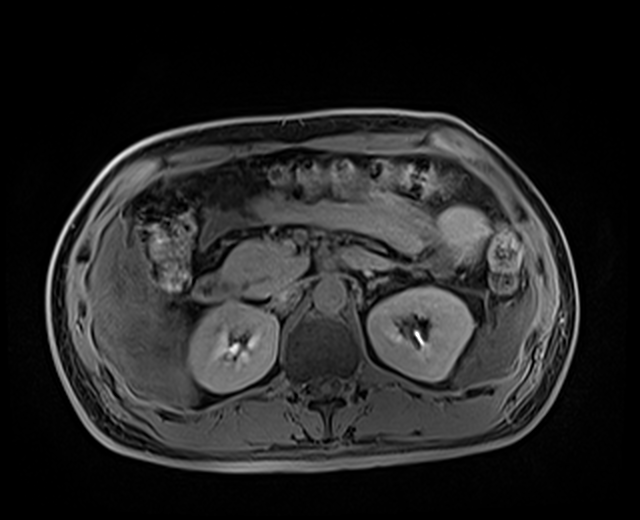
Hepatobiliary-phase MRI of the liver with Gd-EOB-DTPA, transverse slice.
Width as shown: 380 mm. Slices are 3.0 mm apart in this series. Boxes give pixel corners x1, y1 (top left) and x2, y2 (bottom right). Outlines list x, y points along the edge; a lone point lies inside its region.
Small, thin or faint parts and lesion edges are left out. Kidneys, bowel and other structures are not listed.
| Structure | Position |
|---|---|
| right back muscle group (paraspinal) | x1=160 y1=400 x2=321 y2=449 |
| left back muscle group (paraspinal) | x1=336 y1=390 x2=499 y2=439 |